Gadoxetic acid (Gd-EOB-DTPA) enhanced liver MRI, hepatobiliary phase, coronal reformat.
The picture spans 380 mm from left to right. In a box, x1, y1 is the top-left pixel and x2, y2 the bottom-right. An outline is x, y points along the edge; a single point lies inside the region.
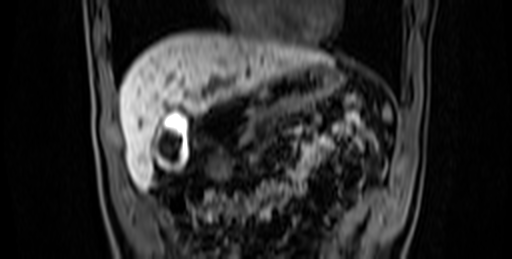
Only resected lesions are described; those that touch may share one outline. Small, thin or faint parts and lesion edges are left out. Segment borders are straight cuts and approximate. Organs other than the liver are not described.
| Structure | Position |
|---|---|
| segment II (left lateral section, superior) | (248, 58) |
| segment III (left lateral section, inferior) | (236, 85) |
| segment IV (left medial section) | (182, 65) |
| segment V (right anterior section, inferior) | (140, 113) |
| segment VIII (right anterior section, superior) | (137, 80) |